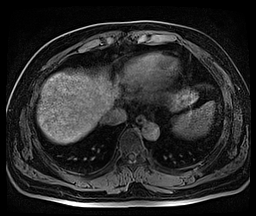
Preoperative liver MRI, hepatobiliary phase (gadoxetate), transverse slice.
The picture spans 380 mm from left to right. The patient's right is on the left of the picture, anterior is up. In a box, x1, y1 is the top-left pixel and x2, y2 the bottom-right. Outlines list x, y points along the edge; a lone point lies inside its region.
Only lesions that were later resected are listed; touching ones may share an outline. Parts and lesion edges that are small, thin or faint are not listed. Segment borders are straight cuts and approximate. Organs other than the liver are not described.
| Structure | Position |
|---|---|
| Couinaud segment II | outline 100,76 106,78 106,79 111,84 115,93 112,103 107,109 104,94 103,93 and box x1=168 y1=90 x2=199 y2=111 |
| Couinaud segment IV | outline 58,73 64,73 68,75 82,73 88,76 99,76 106,110 105,111 46,86 45,84 47,81 |
| Couinaud segment VII | outline 92,124 95,124 84,135 76,140 65,143 53,140 44,132 45,131 |
| Couinaud segment VIII | outline 44,86 102,110 104,112 95,123 44,131 38,121 38,109 41,101 41,93 |
No resected lesion lies on this slice.